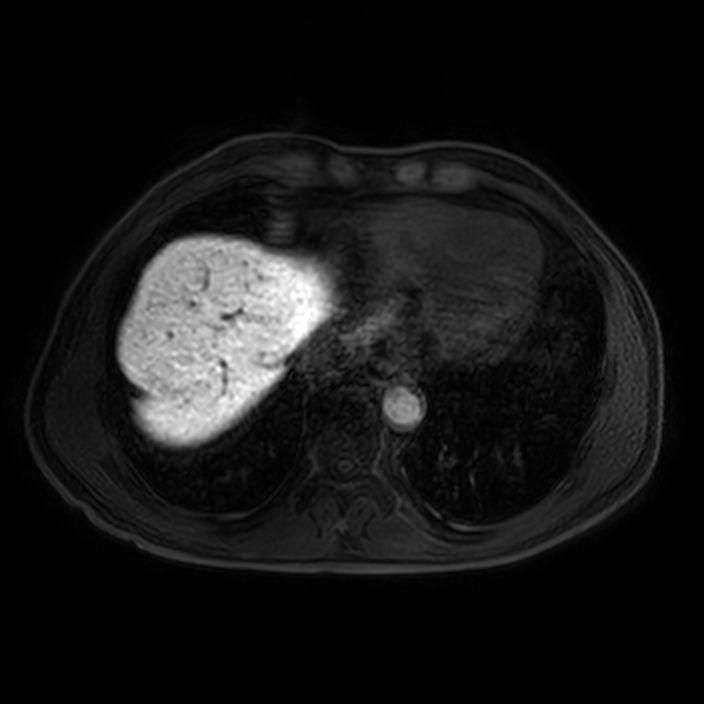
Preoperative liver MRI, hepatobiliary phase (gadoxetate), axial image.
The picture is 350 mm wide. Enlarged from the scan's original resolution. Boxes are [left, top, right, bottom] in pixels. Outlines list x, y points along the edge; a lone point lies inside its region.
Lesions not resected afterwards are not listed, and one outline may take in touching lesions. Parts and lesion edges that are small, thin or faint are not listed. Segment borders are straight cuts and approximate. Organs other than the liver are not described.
Segment 4 lies at (284, 291). Segment 7 is seen at (186, 409). Segment 8: (178, 325).